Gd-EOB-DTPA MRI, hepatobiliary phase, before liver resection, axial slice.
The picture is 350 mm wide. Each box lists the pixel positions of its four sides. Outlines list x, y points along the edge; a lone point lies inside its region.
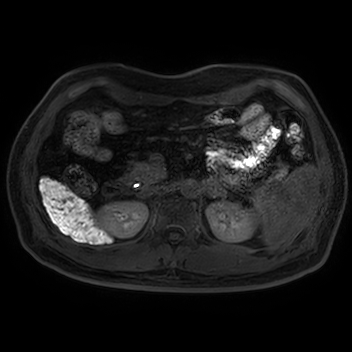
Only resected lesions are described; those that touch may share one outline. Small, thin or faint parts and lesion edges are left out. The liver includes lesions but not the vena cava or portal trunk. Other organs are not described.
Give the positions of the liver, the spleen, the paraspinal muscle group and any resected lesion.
The liver occupies outline (42, 177) (55, 179) (64, 183) (81, 200) (85, 201) (84, 207) (92, 217) (94, 224) (99, 229) (110, 234) (112, 243) (105, 245) (79, 243) (63, 233) (47, 214) (39, 183). The spleen is seen at left=260, top=166, right=315, bottom=245. The right paraspinal muscle group lies at left=81, top=243, right=171, bottom=268. Left paraspinal muscle group: left=176, top=245, right=270, bottom=273.